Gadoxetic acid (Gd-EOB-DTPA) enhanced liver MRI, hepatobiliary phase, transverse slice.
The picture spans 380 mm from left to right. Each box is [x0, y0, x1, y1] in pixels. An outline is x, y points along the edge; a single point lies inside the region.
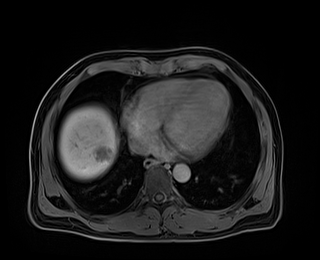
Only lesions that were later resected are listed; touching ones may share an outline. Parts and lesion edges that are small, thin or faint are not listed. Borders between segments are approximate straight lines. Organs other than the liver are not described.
Segment IV (left medial section): outline 89,106 98,106 105,112 113,127 115,136 114,139 78,111 79,109. Segment VII (right posterior section, superior) lies at outline 110,160 112,160 112,162 107,167 101,172 91,176 83,176 70,173 64,166. Segment VIII (right anterior section, superior) lies at outline 73,111 77,111 115,141 113,159 69,165 64,164 61,157 60,128. The lesion occupies outline 98,145 107,146 113,151 113,158 109,162 107,162 105,160 102,162 98,162 93,158 93,150, located in segment VIII, measuring 26 mm on this slice, hypointense to the surrounding liver.